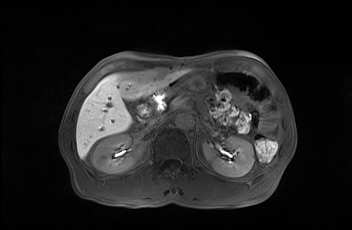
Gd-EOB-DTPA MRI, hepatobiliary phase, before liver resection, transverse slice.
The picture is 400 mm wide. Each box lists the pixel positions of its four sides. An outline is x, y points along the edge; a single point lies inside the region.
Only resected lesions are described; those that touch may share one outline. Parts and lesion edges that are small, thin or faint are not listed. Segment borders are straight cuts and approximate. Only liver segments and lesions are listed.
Findings:
- Segment III: outline (185, 68) (190, 68) (190, 72) (182, 74) (176, 79) (167, 84) (163, 88) (162, 87) (162, 80) (165, 78) (166, 75)
- Segment IV: outline (129, 71) (145, 71) (161, 75) (162, 89) (149, 93) (139, 99) (123, 98) (110, 75) (115, 72)
- Segment V: outline (109, 74) (123, 99) (124, 107) (131, 117) (131, 124) (127, 127) (123, 127) (92, 122) (78, 122) (79, 111) (88, 94)
- Segment VI: outline (77, 122) (122, 127) (127, 128) (127, 129) (97, 139) (91, 145) (86, 155) (81, 158) (77, 153)
This slice passes through no resected lesion.